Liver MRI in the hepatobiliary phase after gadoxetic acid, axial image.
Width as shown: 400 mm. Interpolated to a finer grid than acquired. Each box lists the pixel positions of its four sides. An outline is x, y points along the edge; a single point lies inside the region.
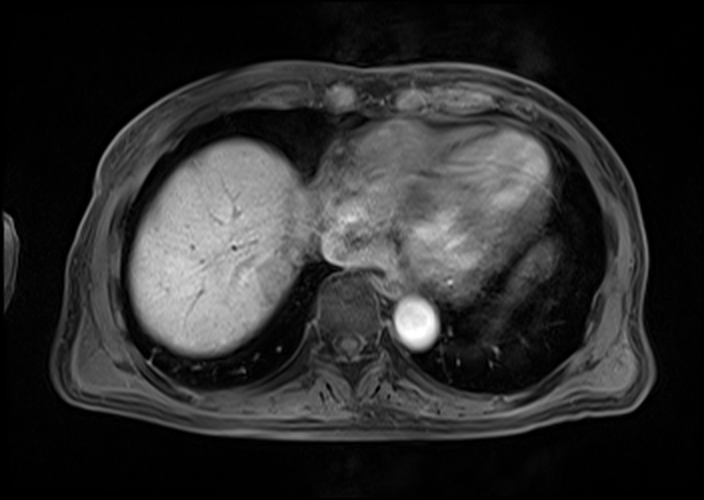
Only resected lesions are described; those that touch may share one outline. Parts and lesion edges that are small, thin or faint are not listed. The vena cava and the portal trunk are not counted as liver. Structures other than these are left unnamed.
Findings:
- Liver: left=130, top=138, right=311, bottom=355
- Hepatic lesion: left=258, top=258, right=291, bottom=303; measuring 27 mm on this slice